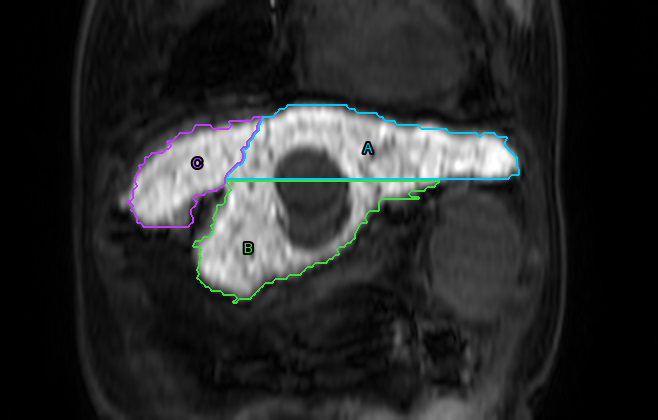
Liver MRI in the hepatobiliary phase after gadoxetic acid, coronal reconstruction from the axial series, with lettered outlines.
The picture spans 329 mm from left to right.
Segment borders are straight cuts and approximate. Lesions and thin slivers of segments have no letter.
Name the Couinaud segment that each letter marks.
A: segment II
B: segment III
C: segment IV